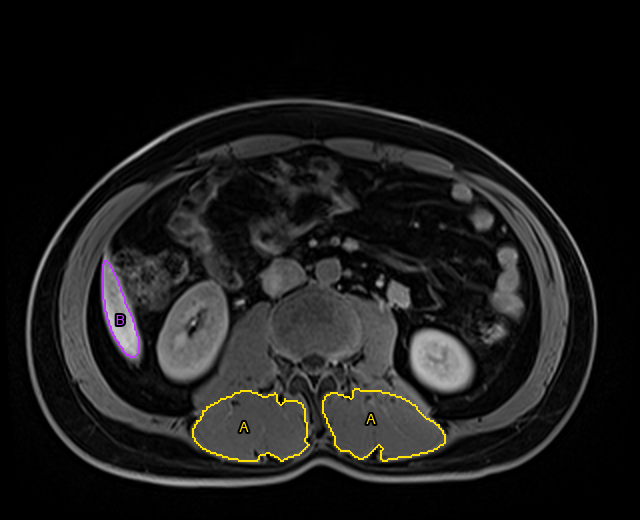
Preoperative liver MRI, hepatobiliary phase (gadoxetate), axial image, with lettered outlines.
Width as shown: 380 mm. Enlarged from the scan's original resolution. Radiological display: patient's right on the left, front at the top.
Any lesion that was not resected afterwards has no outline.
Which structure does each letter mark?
A: paraspinal muscle group
B: liver